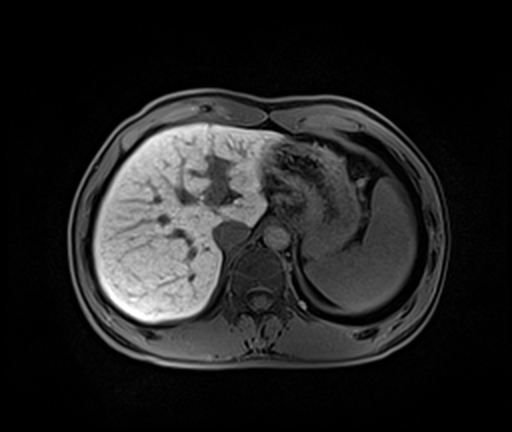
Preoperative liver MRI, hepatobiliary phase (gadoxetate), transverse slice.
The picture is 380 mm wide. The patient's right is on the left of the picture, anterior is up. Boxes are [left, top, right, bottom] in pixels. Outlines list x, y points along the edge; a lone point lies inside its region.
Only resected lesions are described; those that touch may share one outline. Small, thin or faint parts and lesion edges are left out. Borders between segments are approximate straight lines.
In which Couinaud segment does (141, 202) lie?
Segment VIII.
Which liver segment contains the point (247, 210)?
Segment I.
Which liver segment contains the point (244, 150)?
Segment III.
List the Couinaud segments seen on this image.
Segments I, III, IV, VII and VIII.
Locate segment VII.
[94, 234, 221, 321].